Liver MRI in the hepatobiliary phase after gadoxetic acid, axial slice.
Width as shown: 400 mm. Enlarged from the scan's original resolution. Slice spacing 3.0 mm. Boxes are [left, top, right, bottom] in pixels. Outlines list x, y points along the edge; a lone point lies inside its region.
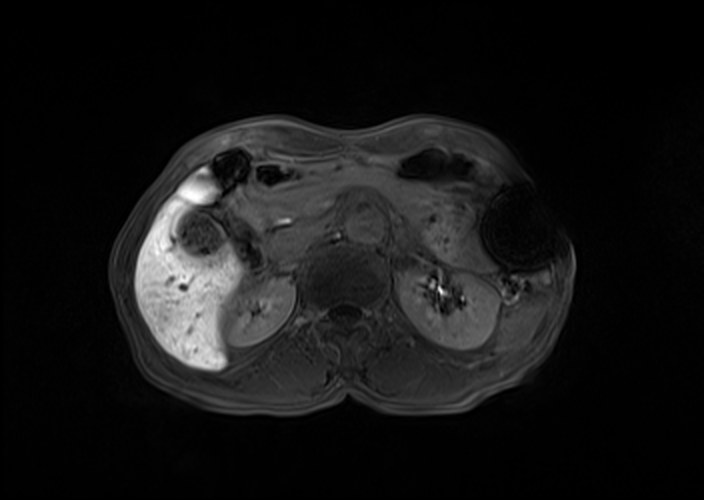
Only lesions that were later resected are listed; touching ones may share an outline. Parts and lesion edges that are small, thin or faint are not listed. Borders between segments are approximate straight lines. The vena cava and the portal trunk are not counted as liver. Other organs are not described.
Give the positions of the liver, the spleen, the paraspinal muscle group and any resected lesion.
The liver lies at outline 170,196 179,196 187,206 187,211 177,220 177,243 190,258 205,260 229,242 239,262 239,283 223,300 217,318 217,331 227,352 227,365 221,369 202,369 168,353 148,329 136,305 140,295 136,293 136,262 158,210. The spleen is seen at outline 536,316 541,316 541,319 539,320 537,327 527,337 524,337 515,343 510,343 509,345 502,345 500,343 500,338 510,328 513,328 516,324 519,324 522,320 535,318. The right paraspinal muscle group lies at (292, 374). Left paraspinal muscle group: outline 396,344 409,344 408,348 426,360 440,366 447,364 463,372 471,378 469,385 457,395 429,399 412,399 384,391 370,381 358,356 364,346 371,346 378,358 385,358.